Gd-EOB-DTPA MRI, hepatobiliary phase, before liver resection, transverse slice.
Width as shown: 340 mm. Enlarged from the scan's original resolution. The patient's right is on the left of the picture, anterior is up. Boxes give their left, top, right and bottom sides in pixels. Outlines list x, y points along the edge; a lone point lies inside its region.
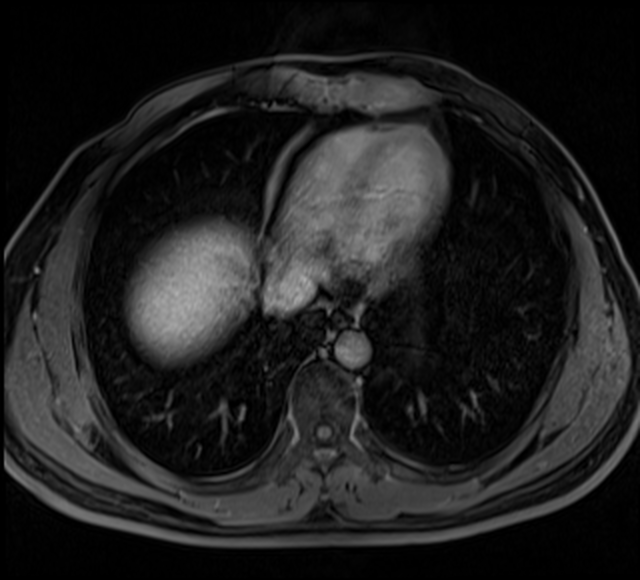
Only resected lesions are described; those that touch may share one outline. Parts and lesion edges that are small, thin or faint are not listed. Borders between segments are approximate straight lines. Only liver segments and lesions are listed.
Segment 7 is seen at outline (214, 318) (217, 318) (217, 321) (211, 329) (179, 349) (166, 349) (158, 345) (144, 331) (152, 328) (183, 326). Segment 8: outline (208, 234) (237, 258) (233, 303) (213, 319) (144, 329) (138, 323) (136, 300) (148, 270) (174, 244).
No lesion that was later resected is cut by this slice.